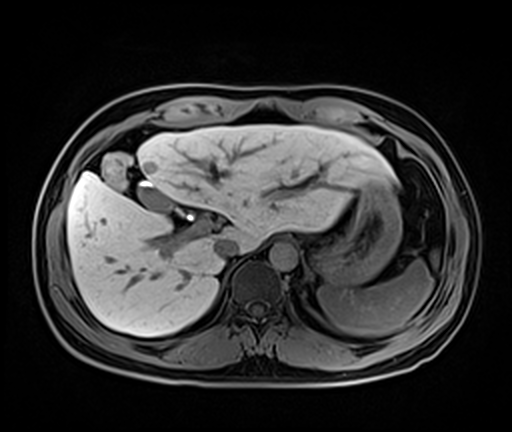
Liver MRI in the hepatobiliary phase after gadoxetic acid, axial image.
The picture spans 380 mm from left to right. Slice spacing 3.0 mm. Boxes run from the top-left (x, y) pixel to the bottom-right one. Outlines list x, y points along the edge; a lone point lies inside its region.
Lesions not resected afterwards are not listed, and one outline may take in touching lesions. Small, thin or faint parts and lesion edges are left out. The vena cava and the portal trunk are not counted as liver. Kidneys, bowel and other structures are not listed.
Anatomy and findings:
- Liver: (68, 122) to (399, 335)
- Spleen: outline 416,260 421,260 425,264 429,277 433,280 429,295 401,325 392,327 385,333 346,333 326,315 316,301 316,292 323,288 324,284 352,294 367,292 399,278
- Lesion: (142, 160) to (157, 175); 12 mm across on this slice